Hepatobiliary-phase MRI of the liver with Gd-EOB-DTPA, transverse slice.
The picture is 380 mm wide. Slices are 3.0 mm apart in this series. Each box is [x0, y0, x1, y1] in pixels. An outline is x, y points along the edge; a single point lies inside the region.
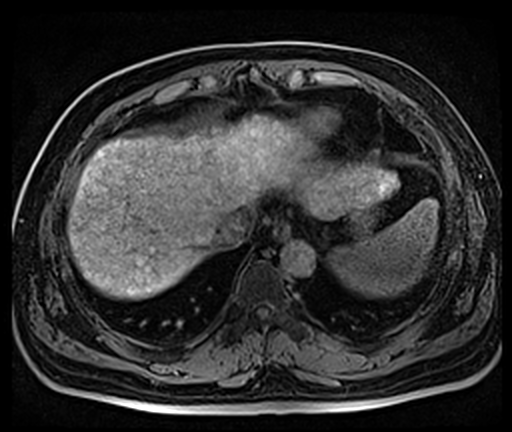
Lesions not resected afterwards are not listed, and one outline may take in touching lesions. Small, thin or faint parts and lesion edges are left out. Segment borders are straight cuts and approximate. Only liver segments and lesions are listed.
S2 lies at outline 254,116 295,126 326,164 338,168 373,166 393,174 393,187 379,199 333,219 310,213 287,189 270,187 251,201 236,205 216,223 192,136 214,130 225,132. S4 occupies outline 146,136 191,136 215,221 86,171 90,160 102,146 114,140 135,140. S7: outline 200,246 205,253 191,269 175,283 145,297 108,295 90,283 80,267. S8 is seen at outline 84,172 215,222 217,225 211,239 199,247 184,247 80,265 70,243 68,224. The lesion lies at outline 312,152 317,152 319,154 319,159 316,159 315,161 302,161 302,158 305,158, in S2, 13 mm across on this slice, darker than the surrounding parenchyma.